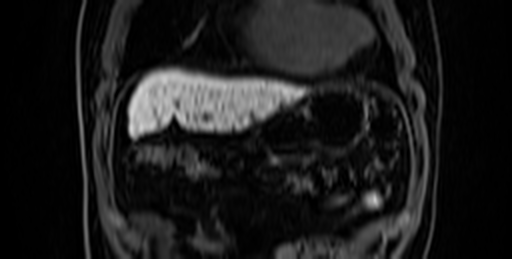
Hepatobiliary-phase MRI of the liver with Gd-EOB-DTPA, coronal reformat.
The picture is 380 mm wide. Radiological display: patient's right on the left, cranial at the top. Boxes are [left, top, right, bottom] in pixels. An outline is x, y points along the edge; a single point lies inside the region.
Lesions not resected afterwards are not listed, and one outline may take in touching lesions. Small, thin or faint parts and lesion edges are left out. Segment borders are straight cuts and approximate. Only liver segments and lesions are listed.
{"Couinaud segment II": "outline 182,69 185,73 202,73 205,77 268,77 271,81 286,81 289,85 300,85 305,91 302,96 180,96 184,75", "Couinaud segment III": "outline 179,97 297,97 297,99 293,100 291,104 279,104 275,112 271,112 269,116 263,116 261,120 251,120 245,128 227,128 224,133 219,133 216,128 184,128 180,124 174,108", "Couinaud segment IV": "outline 156,69 181,69 183,73 179,96 173,106 175,116 163,128 153,128 150,133 131,133 128,128 128,106 132,94 140,82"}
No resected lesion lies on this slice.